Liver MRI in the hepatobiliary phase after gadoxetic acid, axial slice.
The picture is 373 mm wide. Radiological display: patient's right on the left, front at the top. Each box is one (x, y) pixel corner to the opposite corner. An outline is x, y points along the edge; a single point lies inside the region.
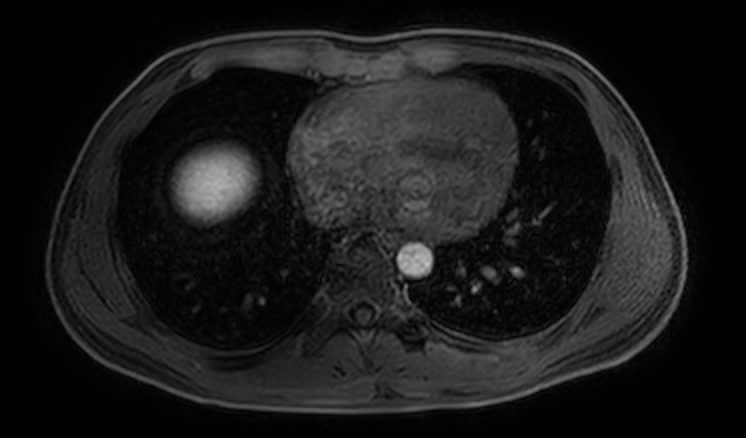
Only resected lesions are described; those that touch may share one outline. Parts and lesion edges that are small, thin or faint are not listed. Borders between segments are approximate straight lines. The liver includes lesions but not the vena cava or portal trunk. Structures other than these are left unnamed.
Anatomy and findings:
- Liver: (172, 144) to (259, 223)